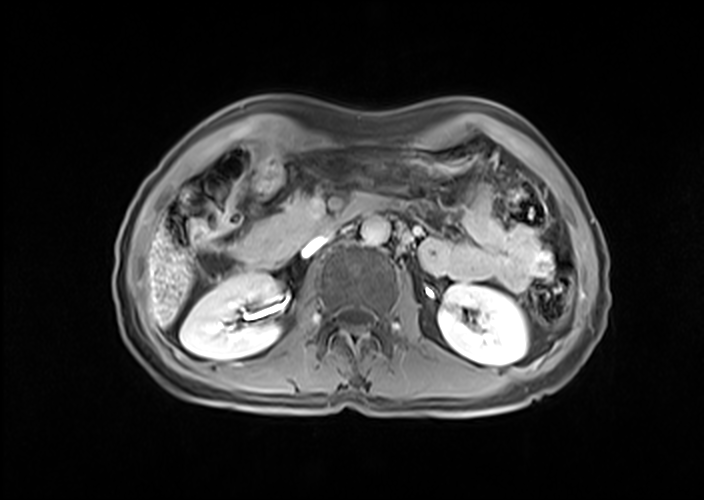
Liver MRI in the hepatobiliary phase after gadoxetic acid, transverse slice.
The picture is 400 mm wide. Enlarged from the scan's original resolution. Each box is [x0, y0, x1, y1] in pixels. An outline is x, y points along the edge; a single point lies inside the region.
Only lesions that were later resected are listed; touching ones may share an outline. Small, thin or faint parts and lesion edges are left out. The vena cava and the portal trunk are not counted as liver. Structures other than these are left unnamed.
The liver occupies [146, 216, 193, 327]. Right paraspinal musculature: [218, 348, 349, 395]. Left paraspinal musculature: [360, 354, 497, 397].
No lesion that was later resected is cut by this slice.